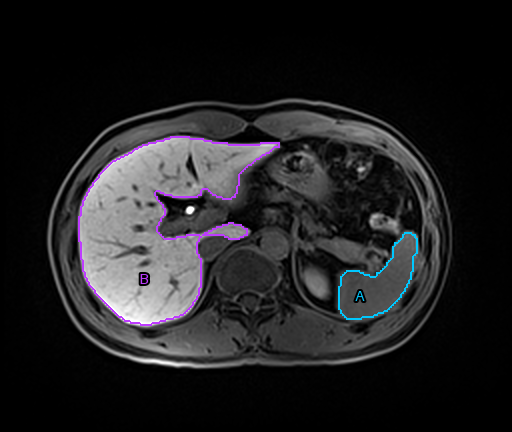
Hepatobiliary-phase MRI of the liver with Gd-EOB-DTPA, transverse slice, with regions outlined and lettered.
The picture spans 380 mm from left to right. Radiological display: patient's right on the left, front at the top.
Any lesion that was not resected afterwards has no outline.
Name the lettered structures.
A: spleen
B: liver